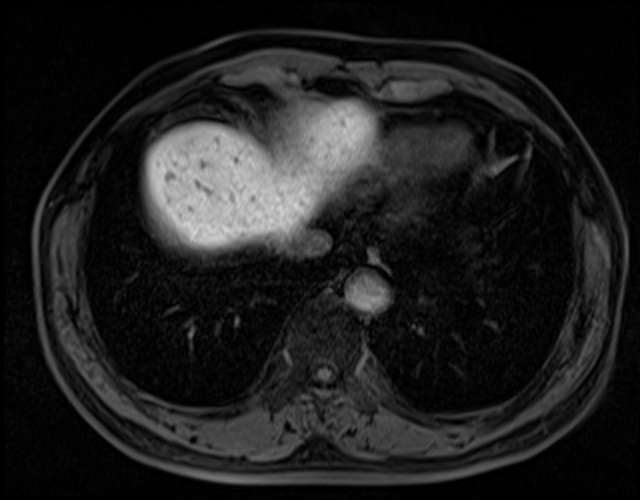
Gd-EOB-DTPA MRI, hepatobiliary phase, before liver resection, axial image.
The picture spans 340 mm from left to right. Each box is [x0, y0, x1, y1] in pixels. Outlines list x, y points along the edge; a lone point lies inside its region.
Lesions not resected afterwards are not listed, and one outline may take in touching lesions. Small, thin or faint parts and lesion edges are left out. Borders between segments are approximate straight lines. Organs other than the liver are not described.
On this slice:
- S2: outline 330,100 355,100 365,106 369,114 369,135 365,147 347,171 320,199 312,108
- S4: outline 304,104 315,104 311,113 319,201 301,219 281,229 272,229 262,221 168,137 176,128 194,122 213,122 247,136 271,162 276,136 286,120
- S8: outline 166,134 180,152 231,192 271,231 215,253 176,247 162,239 144,211 140,160 142,154
No lesion that was later resected is cut by this slice.